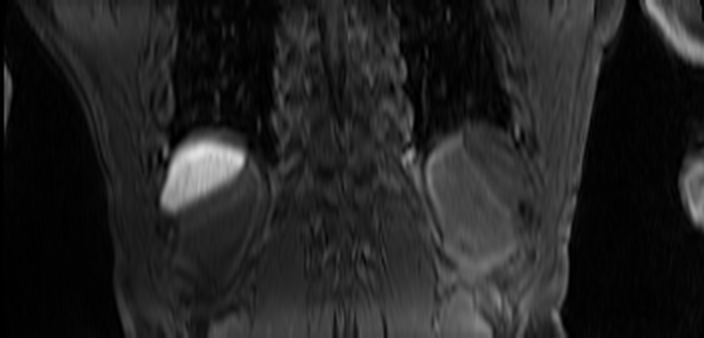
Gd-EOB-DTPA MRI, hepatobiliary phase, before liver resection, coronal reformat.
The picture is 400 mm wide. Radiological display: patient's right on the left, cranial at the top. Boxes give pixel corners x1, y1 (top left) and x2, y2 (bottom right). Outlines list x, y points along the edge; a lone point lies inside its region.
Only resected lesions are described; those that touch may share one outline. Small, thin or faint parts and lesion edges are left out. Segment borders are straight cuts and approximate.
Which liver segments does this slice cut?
Segments 6 and 7.
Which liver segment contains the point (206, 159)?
Segment 7.
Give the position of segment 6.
x1=162 y1=179 x2=235 y2=210.
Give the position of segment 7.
x1=168 y1=137 x2=241 y2=179.